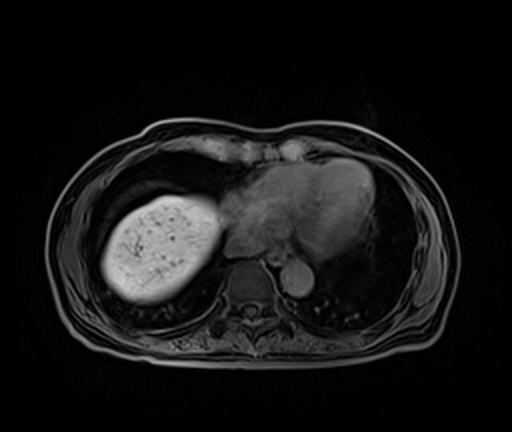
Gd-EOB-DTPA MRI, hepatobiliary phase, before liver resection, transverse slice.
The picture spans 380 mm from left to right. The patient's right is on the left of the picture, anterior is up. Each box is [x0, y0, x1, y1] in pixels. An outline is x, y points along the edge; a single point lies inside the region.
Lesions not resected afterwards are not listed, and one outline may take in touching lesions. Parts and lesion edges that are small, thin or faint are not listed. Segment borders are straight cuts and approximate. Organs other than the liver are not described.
Findings:
- Segment IV (left medial section): (204, 211)
- Segment VII (right posterior section, superior): (137, 276)
- Segment VIII (right anterior section, superior): (160, 227)
No resected lesion lies on this slice.